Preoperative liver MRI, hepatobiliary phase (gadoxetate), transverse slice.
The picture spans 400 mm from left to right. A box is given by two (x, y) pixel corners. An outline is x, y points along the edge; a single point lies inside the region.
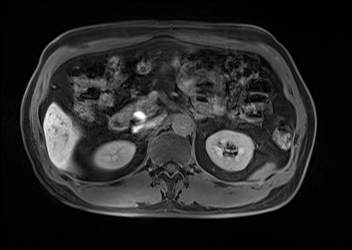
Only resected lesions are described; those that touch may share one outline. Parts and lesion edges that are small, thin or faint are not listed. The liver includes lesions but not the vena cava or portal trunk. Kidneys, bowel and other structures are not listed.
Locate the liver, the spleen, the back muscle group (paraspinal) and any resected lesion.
The liver occupies (43, 103)-(80, 172). Spleen: outline (268, 163) (271, 163) (273, 165) (273, 167) (267, 173) (264, 174) (262, 176) (261, 176) (258, 178) (255, 178) (253, 176) (254, 174) (257, 172) (258, 172). The right back muscle group (paraspinal) is seen at (85, 176)-(167, 205). The left back muscle group (paraspinal) is seen at (177, 176)-(258, 205).
No resected lesion lies on this slice.